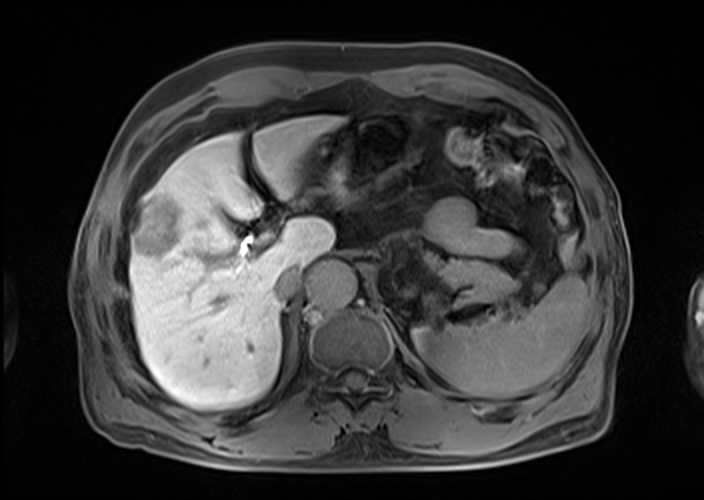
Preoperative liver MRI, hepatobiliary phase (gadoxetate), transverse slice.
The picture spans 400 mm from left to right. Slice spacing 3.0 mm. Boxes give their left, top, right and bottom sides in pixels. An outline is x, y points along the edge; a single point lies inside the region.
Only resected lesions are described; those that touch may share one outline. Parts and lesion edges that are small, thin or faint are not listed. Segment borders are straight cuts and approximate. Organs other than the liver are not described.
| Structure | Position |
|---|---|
| S1 | (304, 239) |
| S3 | (278, 148) |
| S4 | (209, 176) |
| S5 | (170, 272) |
| S6 | (223, 355) |
| lesion | left=132, top=192, right=183, bottom=259; in S5; 39 mm across on this slice; hypointense relative to the liver |